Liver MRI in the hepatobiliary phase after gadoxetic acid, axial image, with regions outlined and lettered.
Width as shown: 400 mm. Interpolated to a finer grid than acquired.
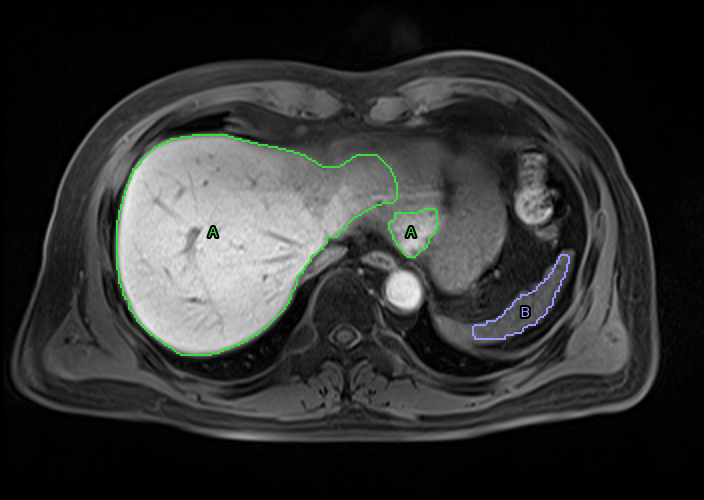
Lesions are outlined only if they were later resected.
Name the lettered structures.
A: liver
B: spleen